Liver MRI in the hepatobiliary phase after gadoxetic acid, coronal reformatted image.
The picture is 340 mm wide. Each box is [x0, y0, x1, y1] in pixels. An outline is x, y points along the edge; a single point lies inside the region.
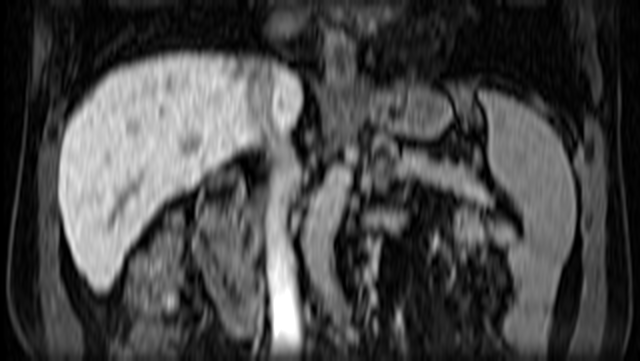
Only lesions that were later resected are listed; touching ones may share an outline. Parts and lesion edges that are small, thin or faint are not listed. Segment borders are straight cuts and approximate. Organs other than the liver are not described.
S1 lies at (286, 100). S5: (129, 179). S6 lies at (98, 240). S8: (187, 96).